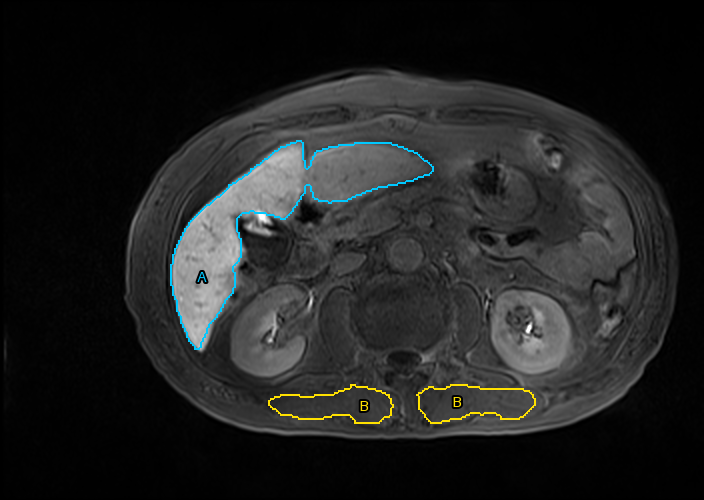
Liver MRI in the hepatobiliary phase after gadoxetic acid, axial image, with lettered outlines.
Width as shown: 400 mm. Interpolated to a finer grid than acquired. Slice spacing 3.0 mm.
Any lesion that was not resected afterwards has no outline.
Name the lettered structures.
A: liver
B: paraspinal muscle group